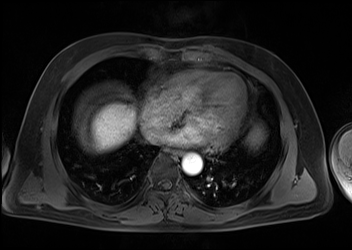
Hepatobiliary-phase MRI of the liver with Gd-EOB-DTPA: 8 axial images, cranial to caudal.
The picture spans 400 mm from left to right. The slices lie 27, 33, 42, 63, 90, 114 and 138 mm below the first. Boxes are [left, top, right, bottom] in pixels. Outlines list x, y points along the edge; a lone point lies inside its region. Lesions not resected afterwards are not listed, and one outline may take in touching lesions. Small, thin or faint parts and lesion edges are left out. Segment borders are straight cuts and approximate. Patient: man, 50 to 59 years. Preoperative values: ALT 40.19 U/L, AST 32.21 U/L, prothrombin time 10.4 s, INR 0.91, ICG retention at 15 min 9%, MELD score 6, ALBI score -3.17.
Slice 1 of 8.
Shows segment VIII.
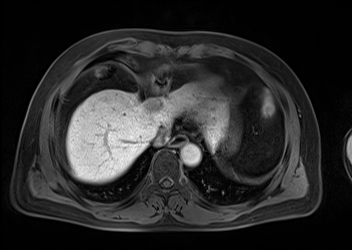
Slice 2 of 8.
Shows segments II, IV, VII and VIII. Lesion at [144, 97, 163, 111], lying in segments II and IV, 23 mm across on this slice, darker than the surrounding parenchyma.
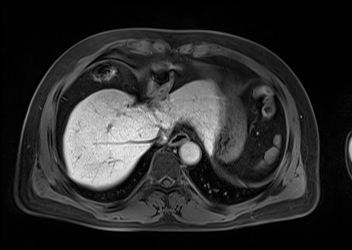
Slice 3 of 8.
Shows segments II, IV, VII and VIII. Lesion at [155, 103, 161, 108], located in segment IV, measuring 8 mm on this slice, darker than the surrounding parenchyma.
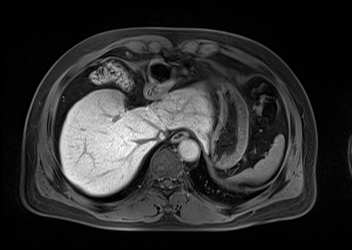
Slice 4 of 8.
Shows segments III, IV, VII and VIII.
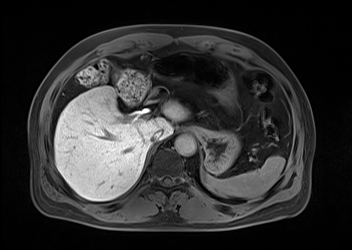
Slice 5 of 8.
Shows segments I, III, V and VI.
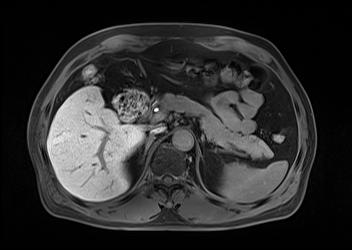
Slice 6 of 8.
Shows segments V and VI.
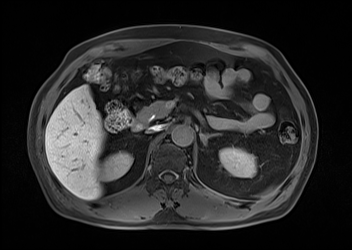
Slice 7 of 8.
Shows segments V and VI.
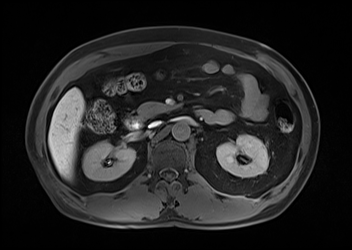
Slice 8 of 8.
Shows segments V and VI.
Summary: lesion in segment IV, extending into segment II, up to 23 mm across; later resected. Pathology after resection: hepatocellular carcinoma. Pathology of the surrounding liver: fibrosis or cirrhosis.
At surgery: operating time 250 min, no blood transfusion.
No post-hepatectomy liver failure of grade B or C was recorded.